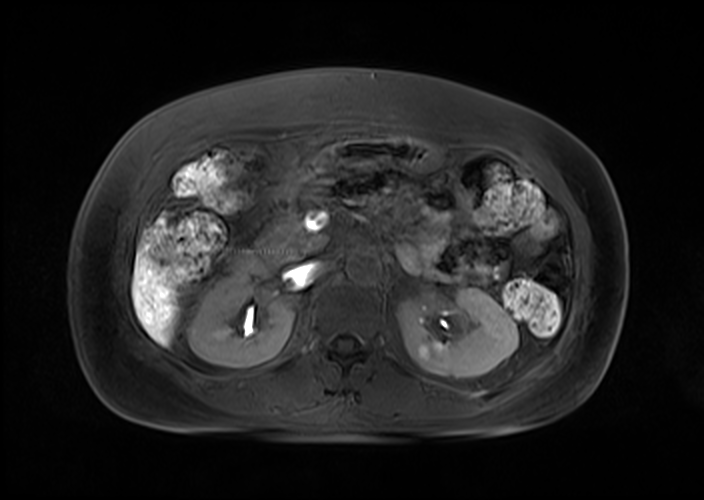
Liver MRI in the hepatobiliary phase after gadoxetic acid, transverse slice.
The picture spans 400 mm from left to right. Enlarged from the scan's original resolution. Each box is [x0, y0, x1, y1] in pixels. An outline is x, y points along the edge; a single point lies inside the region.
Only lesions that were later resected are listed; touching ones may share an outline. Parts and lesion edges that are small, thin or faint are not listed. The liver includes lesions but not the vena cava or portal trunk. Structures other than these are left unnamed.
The liver lies at outline 136,250 141,250 155,262 163,276 165,289 171,296 177,319 169,349 158,345 138,323 138,316 132,305 132,270 138,255. Right back muscle group (paraspinal): (300, 386). The left back muscle group (paraspinal) is seen at (389, 394).